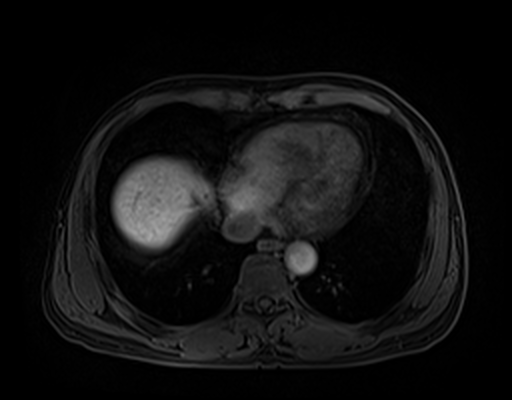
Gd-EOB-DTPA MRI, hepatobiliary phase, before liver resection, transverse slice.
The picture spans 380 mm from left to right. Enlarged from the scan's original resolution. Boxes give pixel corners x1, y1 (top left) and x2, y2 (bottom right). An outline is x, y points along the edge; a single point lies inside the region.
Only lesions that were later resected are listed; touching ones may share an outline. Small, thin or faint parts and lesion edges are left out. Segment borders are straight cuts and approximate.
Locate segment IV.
Outline 158,158 181,162 189,166 189,169 203,184 203,195 195,203 192,203 189,199 178,195 175,191 164,187 161,183 134,169 142,162 157,160.
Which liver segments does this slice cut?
Segments IV and VIII.
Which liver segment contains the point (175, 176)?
Segment IV.
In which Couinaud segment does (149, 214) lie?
Segment VIII.